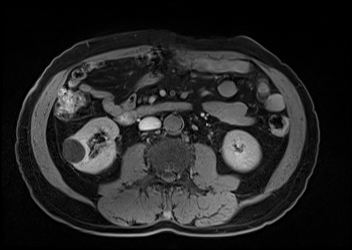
Preoperative liver MRI, hepatobiliary phase (gadoxetate), transverse slice.
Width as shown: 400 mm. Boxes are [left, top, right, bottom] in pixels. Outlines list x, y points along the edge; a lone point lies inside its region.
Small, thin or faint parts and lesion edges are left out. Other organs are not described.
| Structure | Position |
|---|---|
| right paraspinal muscle group (erector spinae) | [99, 188, 160, 224] |
| left paraspinal muscle group (erector spinae) | [172, 190, 236, 225] |